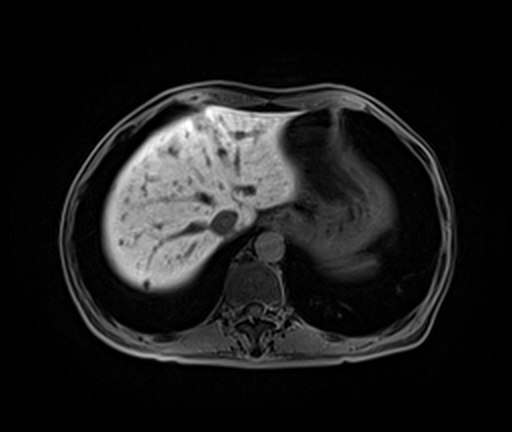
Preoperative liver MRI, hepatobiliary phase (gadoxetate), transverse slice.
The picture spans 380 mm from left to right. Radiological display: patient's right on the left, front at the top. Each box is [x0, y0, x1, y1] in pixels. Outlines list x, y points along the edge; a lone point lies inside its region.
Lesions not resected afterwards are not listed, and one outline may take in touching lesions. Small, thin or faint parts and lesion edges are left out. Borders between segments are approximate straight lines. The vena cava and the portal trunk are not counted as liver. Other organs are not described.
On this slice:
- Liver: [102, 108, 295, 289]
No resected lesion lies on this slice.